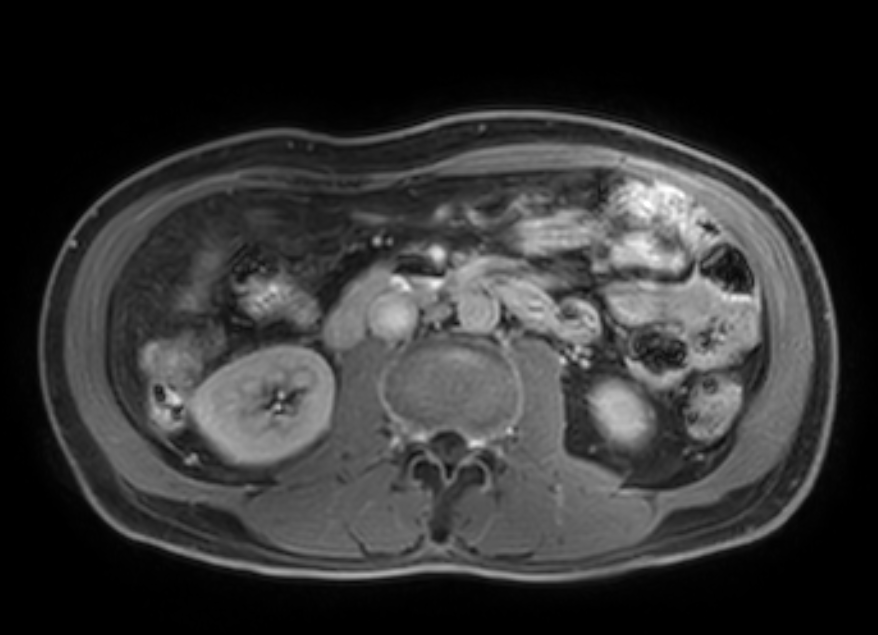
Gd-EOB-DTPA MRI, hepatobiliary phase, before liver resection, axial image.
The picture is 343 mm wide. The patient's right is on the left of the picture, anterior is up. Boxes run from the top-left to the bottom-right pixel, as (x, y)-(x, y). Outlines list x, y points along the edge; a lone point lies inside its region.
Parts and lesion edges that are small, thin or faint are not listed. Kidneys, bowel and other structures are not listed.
The right paraspinal muscle group lies at (250, 463)-(430, 556). The left paraspinal muscle group occupies (452, 452)-(651, 554).